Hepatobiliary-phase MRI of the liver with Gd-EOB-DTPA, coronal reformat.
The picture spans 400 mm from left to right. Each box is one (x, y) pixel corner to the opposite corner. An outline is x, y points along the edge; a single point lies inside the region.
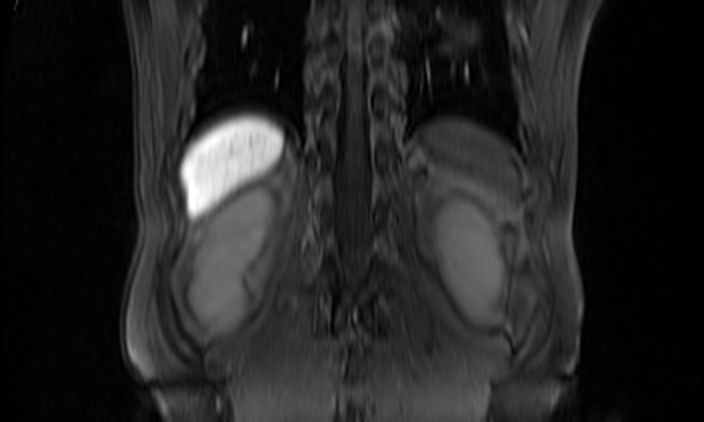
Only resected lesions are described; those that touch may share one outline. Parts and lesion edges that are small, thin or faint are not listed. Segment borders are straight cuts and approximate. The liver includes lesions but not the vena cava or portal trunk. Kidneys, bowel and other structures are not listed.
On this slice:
- Liver: outline 229,111 258,111 261,121 274,121 285,133 281,138 283,151 276,163 269,164 266,173 253,173 250,178 245,178 236,189 229,189 212,210 197,215 193,221 182,188 184,159 196,138 204,135 206,127 214,127
- Spleen: outline 438,127 473,127 485,137 494,137 497,146 503,149 507,167 489,173 486,168 459,163 456,157 443,157 432,146
No lesion that was later resected is cut by this slice.